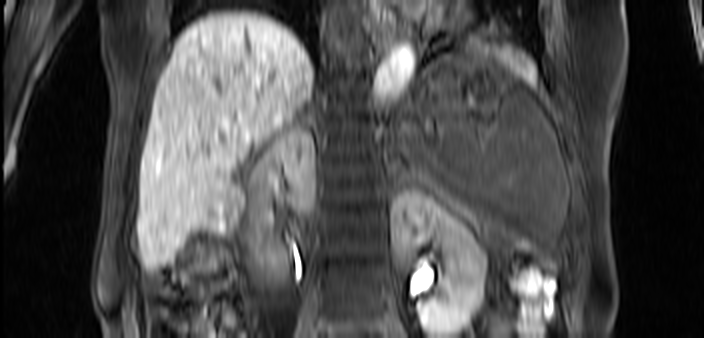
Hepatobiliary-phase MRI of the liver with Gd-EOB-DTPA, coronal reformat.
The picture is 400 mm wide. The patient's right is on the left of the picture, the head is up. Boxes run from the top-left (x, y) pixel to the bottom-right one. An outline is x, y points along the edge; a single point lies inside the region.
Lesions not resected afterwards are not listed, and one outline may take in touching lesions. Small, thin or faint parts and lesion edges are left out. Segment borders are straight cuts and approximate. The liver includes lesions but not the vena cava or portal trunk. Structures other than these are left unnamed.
{"liver": "outline 218,11 257,11 276,26 284,26 307,54 313,88 302,110 252,142 229,170 229,183 241,191 239,220 228,226 195,226 174,263 145,268 138,252 140,165 152,96 168,67 174,43 193,21 216,16 and point (523, 63)", "spleen": "outline 401,121 412,121 413,125 415,127 419,128 419,135 416,142 403,142 402,141 402,138 398,135 398,133 402,130 400,125 and outline 497,79 526,90 551,122 569,180 560,237 525,226 531,216 475,216 472,205 408,162 440,148 447,127 474,127 477,137 490,132 492,107 502,104 490,98"}